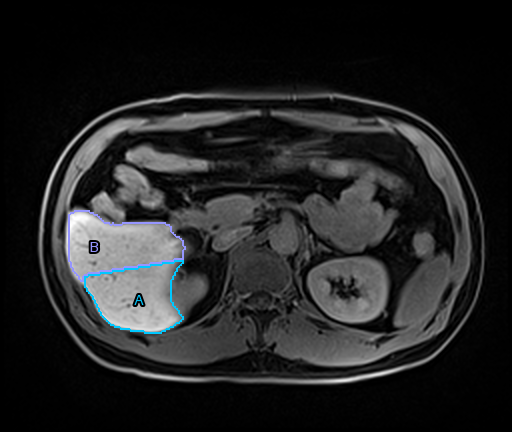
Hepatobiliary-phase MRI of the liver with Gd-EOB-DTPA, axial image, with lettered outlines.
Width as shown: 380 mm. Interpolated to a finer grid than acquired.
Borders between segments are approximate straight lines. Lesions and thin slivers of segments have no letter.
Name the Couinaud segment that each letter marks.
A: segment VI (right posterior section, inferior)
B: segment V (right anterior section, inferior)